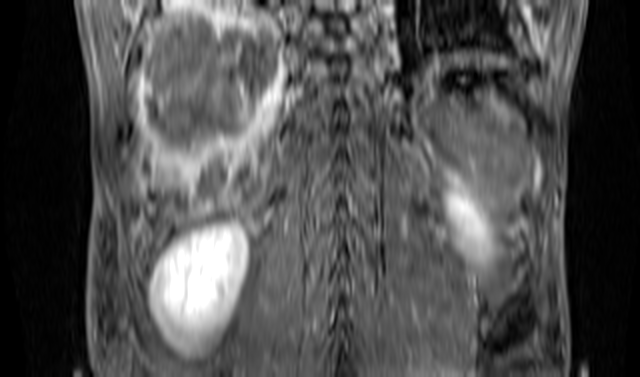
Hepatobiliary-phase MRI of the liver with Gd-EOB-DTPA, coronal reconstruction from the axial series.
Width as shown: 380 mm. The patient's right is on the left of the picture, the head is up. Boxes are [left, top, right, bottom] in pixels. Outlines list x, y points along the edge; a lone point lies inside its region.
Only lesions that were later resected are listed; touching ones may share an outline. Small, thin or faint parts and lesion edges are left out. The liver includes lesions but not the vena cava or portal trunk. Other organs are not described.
{"liver": "outline 174,0 253,0 267,7 265,16 273,19 267,27 281,36 275,42 285,72 275,78 283,89 281,110 263,139 251,142 253,157 229,172 235,187 208,211 199,211 184,187 147,182 146,172 136,169 146,145 134,110 140,42 150,39 146,30 162,22 158,13", "spleen": "outline 421,106 513,107 507,128 517,131 521,157 531,160 521,166 523,181 511,189 520,223 493,217 480,204 474,189 462,181 458,158 432,157 432,148 440,145 440,119", "focal liver lesion": "outline 174,0 253,0 273,19 253,27 277,30 283,63 234,152 142,157 158,142 142,122 150,83 136,75 140,42 165,12 180,10 and outline 197,171 226,171 229,178 227,187 217,195 208,211 199,211 196,204 194,184; 115 mm across on this slice (largest piece)"}